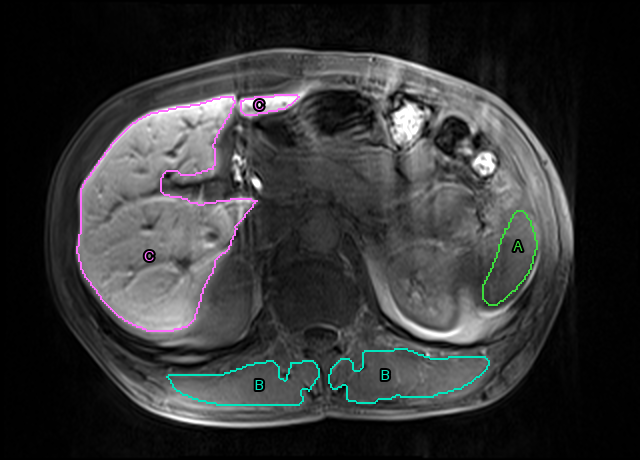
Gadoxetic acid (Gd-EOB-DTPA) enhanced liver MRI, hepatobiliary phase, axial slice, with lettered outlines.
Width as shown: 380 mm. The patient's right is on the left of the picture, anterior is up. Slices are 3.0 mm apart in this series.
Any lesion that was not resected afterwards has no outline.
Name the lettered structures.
A: spleen
B: back muscle group (paraspinal)
C: liver